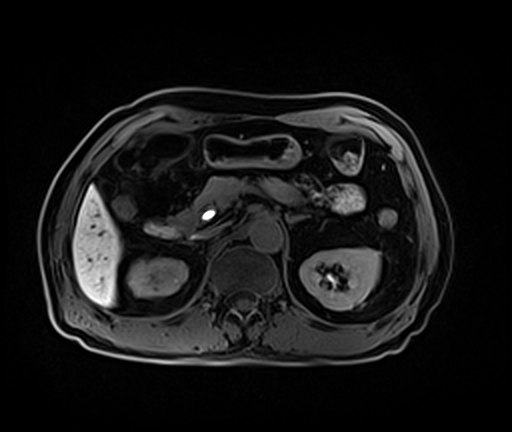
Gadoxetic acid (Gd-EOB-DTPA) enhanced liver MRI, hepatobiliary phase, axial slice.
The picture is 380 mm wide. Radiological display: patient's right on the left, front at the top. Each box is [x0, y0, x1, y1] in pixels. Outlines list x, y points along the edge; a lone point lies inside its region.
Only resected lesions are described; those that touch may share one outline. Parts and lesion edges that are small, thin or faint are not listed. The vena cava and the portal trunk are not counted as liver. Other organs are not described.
Liver: [72, 186, 119, 305]. The right paraspinal musculature lies at [114, 302, 239, 351]. Left paraspinal musculature: [248, 312, 363, 353].